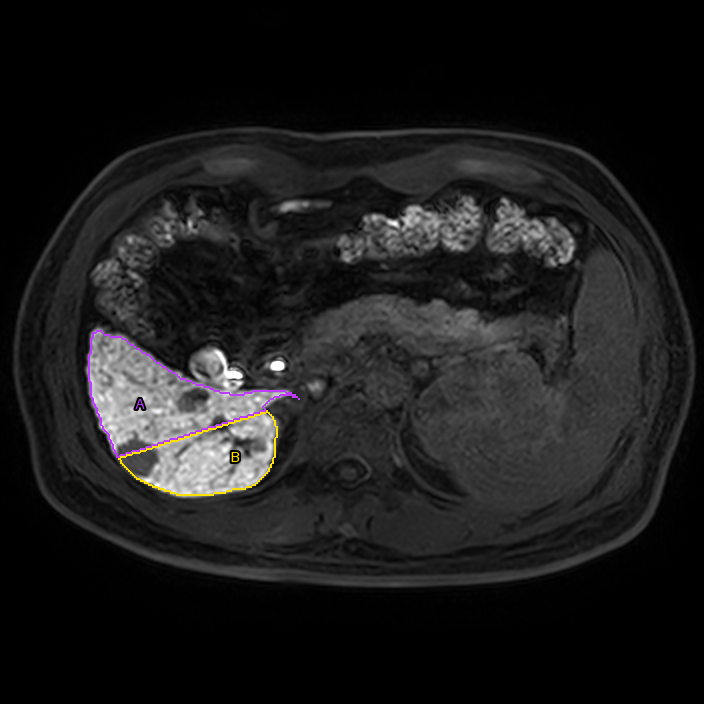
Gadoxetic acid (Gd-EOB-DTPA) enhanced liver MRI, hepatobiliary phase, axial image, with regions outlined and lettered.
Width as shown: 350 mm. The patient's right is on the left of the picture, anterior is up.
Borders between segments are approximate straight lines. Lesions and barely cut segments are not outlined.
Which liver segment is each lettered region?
A: Couinaud segment V
B: Couinaud segment VI